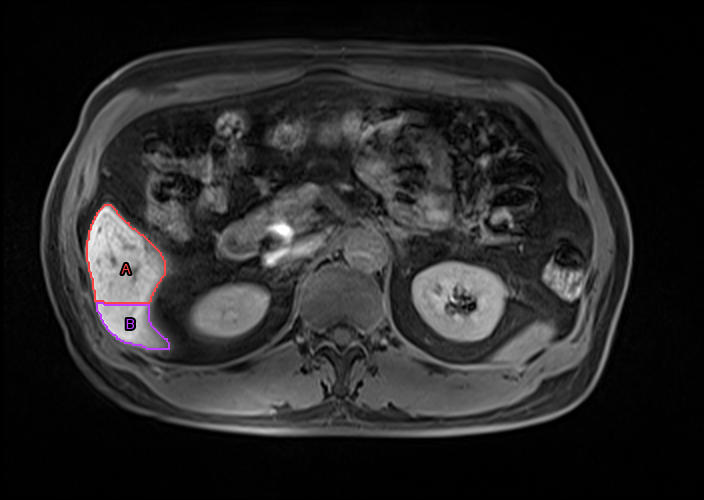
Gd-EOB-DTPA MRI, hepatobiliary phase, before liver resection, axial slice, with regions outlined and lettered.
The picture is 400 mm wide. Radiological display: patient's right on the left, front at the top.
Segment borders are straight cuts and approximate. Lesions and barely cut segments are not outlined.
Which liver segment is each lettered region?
A: segment V
B: segment VI